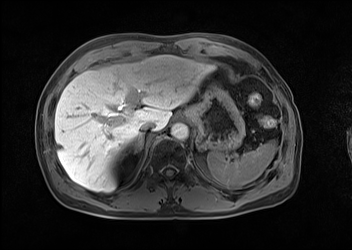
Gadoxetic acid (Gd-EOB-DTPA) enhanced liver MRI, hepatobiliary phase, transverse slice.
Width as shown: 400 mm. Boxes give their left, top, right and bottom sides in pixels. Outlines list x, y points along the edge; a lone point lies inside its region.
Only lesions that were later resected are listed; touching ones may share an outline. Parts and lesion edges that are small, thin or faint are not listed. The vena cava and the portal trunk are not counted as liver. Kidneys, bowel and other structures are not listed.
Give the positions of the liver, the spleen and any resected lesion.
Liver: outline (163, 55) (215, 64) (216, 68) (203, 78) (189, 99) (171, 110) (164, 127) (153, 130) (156, 124) (146, 122) (137, 135) (123, 147) (117, 160) (118, 165) (113, 169) (116, 180) (114, 190) (97, 192) (75, 183) (57, 155) (59, 147) (55, 141) (54, 116) (63, 89) (77, 75) (95, 70) (99, 66) (139, 62). The spleen is seen at left=207, top=144, right=273, bottom=184.
This slice passes through no resected lesion.